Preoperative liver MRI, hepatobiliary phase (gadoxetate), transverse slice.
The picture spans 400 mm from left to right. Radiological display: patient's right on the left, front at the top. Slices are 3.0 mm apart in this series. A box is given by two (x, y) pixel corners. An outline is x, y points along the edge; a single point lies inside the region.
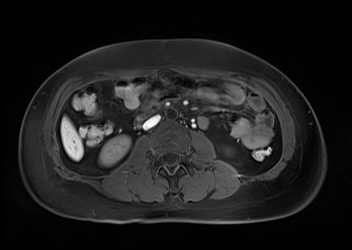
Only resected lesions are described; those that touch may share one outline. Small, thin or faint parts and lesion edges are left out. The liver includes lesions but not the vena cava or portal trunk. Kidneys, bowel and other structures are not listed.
The liver is seen at outline (64, 116) (68, 118) (80, 139) (82, 154) (78, 159) (73, 158) (68, 153) (63, 143) (61, 134) (61, 122). The right paraspinal muscle group (erector spinae) occupies outline (146, 168) (150, 168) (153, 179) (161, 177) (166, 180) (167, 190) (163, 195) (162, 201) (143, 200) (139, 194) (136, 198) (126, 199) (105, 188) (104, 181) (108, 178). The left paraspinal muscle group (erector spinae) lies at outline (202, 170) (217, 170) (234, 177) (235, 181) (239, 184) (237, 190) (225, 196) (212, 196) (216, 190) (215, 187) (204, 196) (203, 199) (186, 199) (180, 187) (180, 180) (183, 178) (184, 175) (191, 175).